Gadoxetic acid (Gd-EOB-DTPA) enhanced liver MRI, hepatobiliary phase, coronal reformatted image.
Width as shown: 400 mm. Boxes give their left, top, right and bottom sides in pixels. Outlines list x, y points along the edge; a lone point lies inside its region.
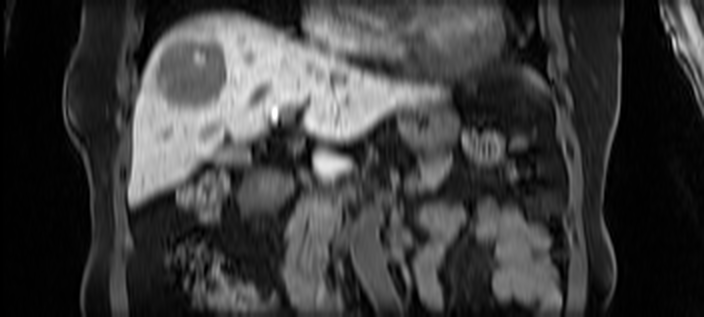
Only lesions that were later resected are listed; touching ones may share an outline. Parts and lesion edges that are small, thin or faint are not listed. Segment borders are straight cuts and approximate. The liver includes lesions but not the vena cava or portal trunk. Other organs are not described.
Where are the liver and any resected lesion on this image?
The liver is seen at outline (204, 11) (239, 11) (287, 42) (340, 58) (363, 74) (441, 85) (445, 99) (436, 105) (395, 105) (356, 136) (335, 142) (335, 151) (349, 162) (334, 179) (323, 179) (314, 167) (318, 138) (304, 125) (308, 107) (285, 105) (264, 131) (244, 142) (223, 142) (209, 157) (201, 157) (186, 179) (131, 205) (134, 112) (154, 48) (173, 26). Hepatic lesion: outline (177, 37) (212, 37) (223, 48) (225, 88) (214, 105) (167, 105) (162, 91) (156, 88) (158, 80) (154, 75) (162, 51) (160, 43) (174, 42), located in Couinaud segment VIII, longest diameter 47 mm here, hypointense relative to the liver.